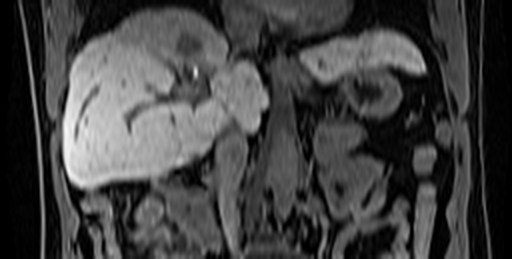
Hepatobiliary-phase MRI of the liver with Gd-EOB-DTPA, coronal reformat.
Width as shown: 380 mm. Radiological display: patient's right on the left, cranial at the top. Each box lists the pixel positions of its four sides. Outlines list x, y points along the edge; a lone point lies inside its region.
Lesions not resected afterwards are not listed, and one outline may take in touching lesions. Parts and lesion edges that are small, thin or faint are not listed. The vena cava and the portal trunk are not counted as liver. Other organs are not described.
Liver: outline (141, 8) (198, 12) (225, 37) (225, 61) (249, 61) (263, 82) (259, 87) (269, 94) (269, 104) (257, 106) (259, 124) (252, 133) (234, 116) (223, 124) (216, 124) (214, 117) (209, 144) (188, 165) (160, 177) (99, 181) (84, 189) (66, 172) (62, 144) (72, 61) (85, 40) (121, 28) (122, 21) and outline (371, 28) (394, 28) (402, 36) (410, 36) (413, 47) (419, 49) (427, 65) (423, 75) (405, 72) (401, 64) (386, 64) (384, 68) (365, 68) (362, 64) (360, 68) (341, 72) (330, 84) (317, 84) (310, 69) (303, 68) (298, 59) (310, 45) (324, 45) (337, 36) (361, 36). The spleen occupies outline (439, 121) (446, 121) (449, 126) (449, 140) (448, 141) (443, 141) (442, 138) (437, 137) (434, 132) (434, 130) (438, 128). The focal liver lesion is seen at outline (187, 28) (192, 36) (196, 36) (198, 40) (203, 41) (203, 51) (198, 56) (185, 56) (183, 52) (176, 51) (176, 41) (182, 39) (182, 33), 22 mm across on this slice, darker than the surrounding parenchyma.